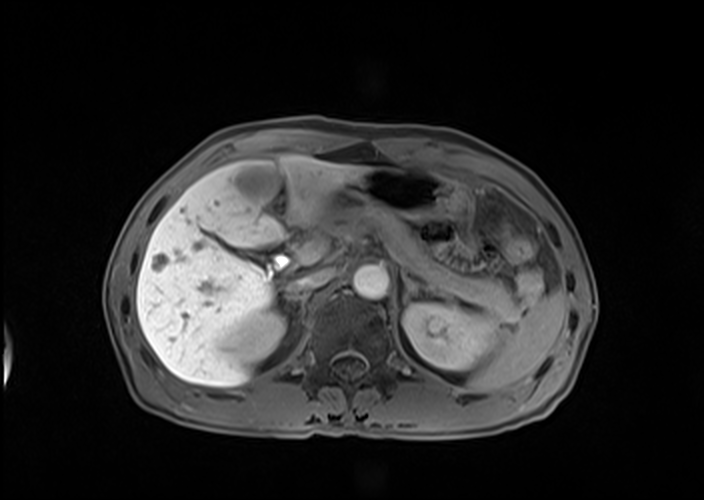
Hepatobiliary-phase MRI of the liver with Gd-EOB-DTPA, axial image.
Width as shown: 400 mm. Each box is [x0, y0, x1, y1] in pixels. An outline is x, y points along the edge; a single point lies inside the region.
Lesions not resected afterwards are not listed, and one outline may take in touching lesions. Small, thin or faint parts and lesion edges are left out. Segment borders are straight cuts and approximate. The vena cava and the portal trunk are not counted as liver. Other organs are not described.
{"liver": "outline 244,160 269,160 281,180 277,195 257,216 263,241 257,247 230,245 211,227 207,235 228,254 251,262 267,276 271,301 241,322 229,344 231,357 249,374 249,381 239,387 208,387 178,377 160,361 138,321 138,282 146,248 160,220 184,190 210,172 and outline 284,154 305,156 332,164 367,166 371,171 332,191 319,213 300,219 288,209 288,186 284,172 278,165 280,156", "spleen": "outline 556,294 561,296 561,315 557,320 557,331 553,332 553,339 543,350 543,355 515,381 500,383 499,387 474,387 472,380 492,365 496,350 518,331 528,312", "right paraspinal muscle group": "(281, 404)", "left paraspinal muscle group": "(411, 404)", "hepatic lesion": "outline 248,166 269,166 277,172 281,181 267,197 244,195 234,185 234,176; located in Couinaud segment IV; longest diameter 27 mm here; hypointense relative to the liver"}